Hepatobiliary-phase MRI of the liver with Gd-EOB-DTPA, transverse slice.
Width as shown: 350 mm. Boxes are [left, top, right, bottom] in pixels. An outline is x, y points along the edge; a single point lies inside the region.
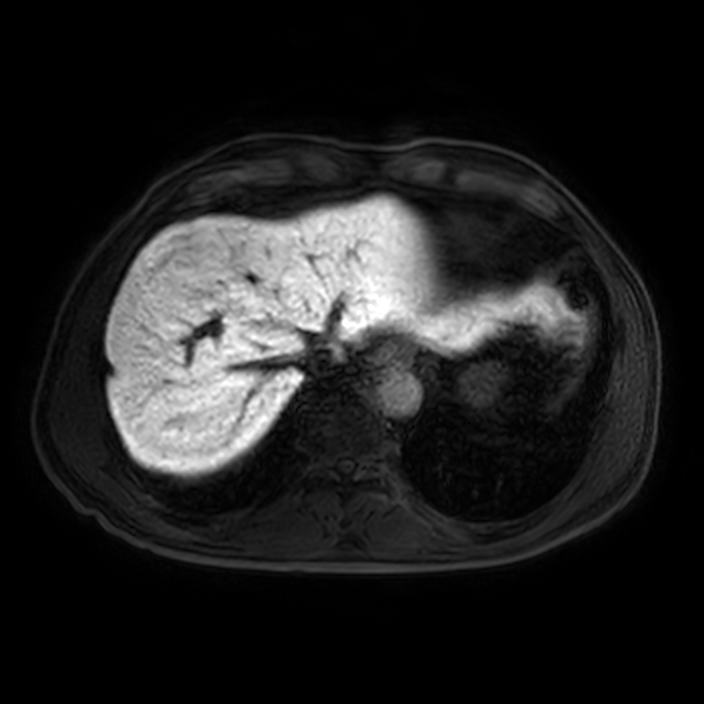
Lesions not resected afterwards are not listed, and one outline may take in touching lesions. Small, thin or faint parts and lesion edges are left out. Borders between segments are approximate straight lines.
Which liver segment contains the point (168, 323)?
Segment 8.
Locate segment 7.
Outline 266,364 291,368 301,376 301,381 267,429 225,463 199,473 178,473 144,465 128,449 112,413 110,384 181,380 216,370.
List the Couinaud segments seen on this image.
Segments 2, 4, 7 and 8.
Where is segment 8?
Outline 154,242 230,298 299,334 301,347 265,365 228,367 181,379 110,383 114,368 106,351 108,320 130,268.